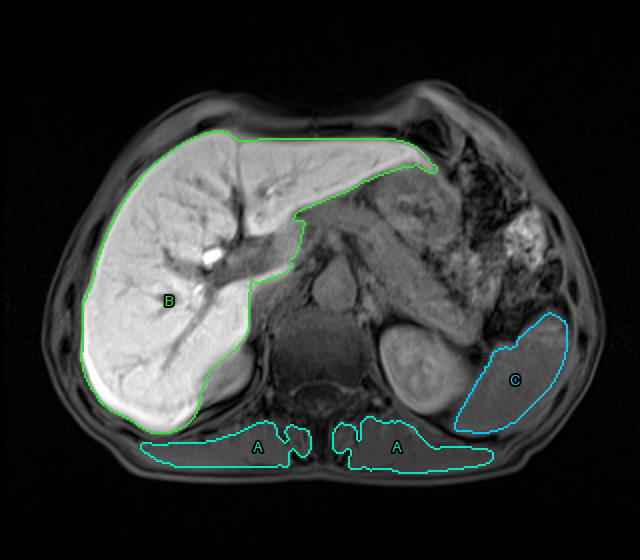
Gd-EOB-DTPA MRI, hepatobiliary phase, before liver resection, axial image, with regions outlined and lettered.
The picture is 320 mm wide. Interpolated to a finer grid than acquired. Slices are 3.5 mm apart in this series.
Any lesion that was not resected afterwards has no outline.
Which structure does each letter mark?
A: paraspinal musculature
B: liver
C: spleen